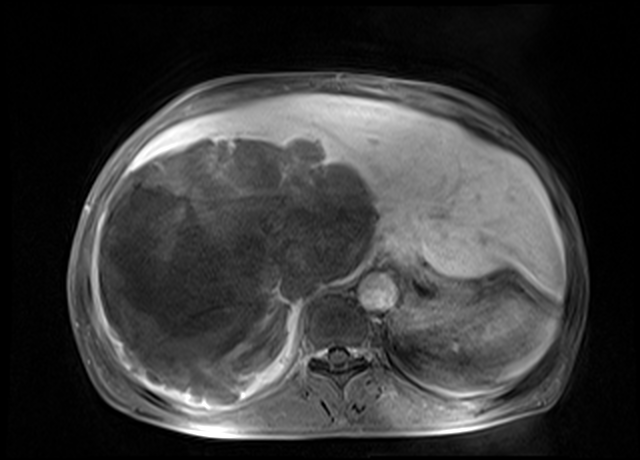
Liver MRI in the hepatobiliary phase after gadoxetic acid, transverse slice.
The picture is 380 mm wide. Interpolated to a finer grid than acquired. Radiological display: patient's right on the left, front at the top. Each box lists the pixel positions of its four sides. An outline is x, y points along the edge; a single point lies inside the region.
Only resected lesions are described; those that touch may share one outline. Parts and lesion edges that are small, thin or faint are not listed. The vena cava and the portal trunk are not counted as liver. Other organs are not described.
The liver occupies outline (288, 92) (367, 96) (463, 126) (527, 162) (543, 182) (563, 234) (565, 287) (559, 303) (546, 301) (517, 263) (502, 265) (487, 277) (454, 279) (424, 265) (421, 255) (408, 265) (384, 247) (349, 285) (305, 300) (289, 361) (251, 401) (237, 407) (196, 407) (134, 377) (120, 363) (90, 301) (92, 232) (106, 194) (160, 130) (232, 102) and outline (552, 316) (557, 316) (557, 327) (555, 328) (555, 333) (549, 340) (549, 343) (543, 348) (543, 351) (537, 356) (537, 359) (527, 369) (524, 369) (521, 373) (516, 373) (513, 377) (508, 377) (507, 379) (500, 379) (499, 377) (496, 377) (496, 372) (504, 364) (511, 362) (514, 358) (517, 358) (524, 352) (527, 352) (538, 341) (544, 322). The spleen lies at outline (516, 296) (525, 296) (539, 306) (544, 314) (555, 320) (557, 329) (549, 347) (537, 361) (509, 379) (487, 385) (440, 383) (416, 371) (394, 345) (396, 338) (404, 334) (441, 328) (490, 306) (505, 304). The hepatic lesion is seen at outline (202, 136) (319, 140) (321, 163) (353, 164) (381, 214) (375, 233) (383, 241) (355, 273) (289, 312) (287, 349) (231, 407) (190, 403) (132, 373) (104, 321) (96, 281) (98, 236) (114, 188) (130, 170), longest diameter 181 mm here, hypointense to the surrounding liver.